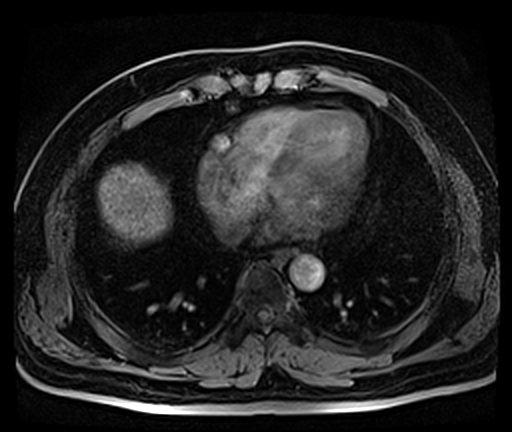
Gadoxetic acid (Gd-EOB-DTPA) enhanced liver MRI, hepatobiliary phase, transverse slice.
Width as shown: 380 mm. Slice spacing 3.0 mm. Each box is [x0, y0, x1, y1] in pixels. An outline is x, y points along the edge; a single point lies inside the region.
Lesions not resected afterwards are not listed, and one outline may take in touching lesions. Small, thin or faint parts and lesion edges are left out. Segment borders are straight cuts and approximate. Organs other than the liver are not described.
{"Couinaud segment IV": "(134, 177)", "Couinaud segment VIII": "(134, 216)"}
This slice passes through no resected lesion.